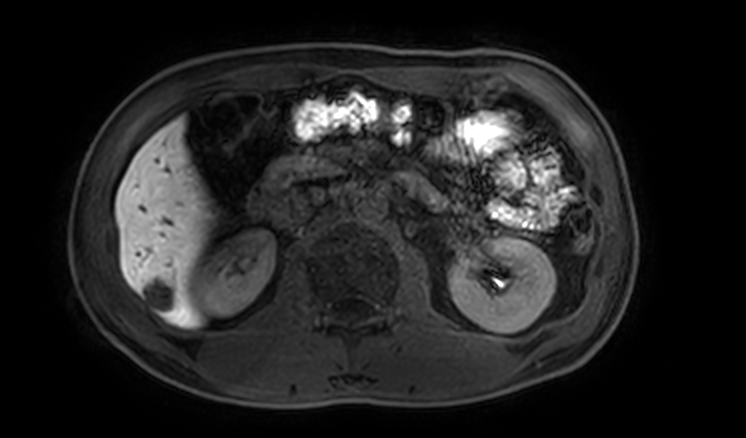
Gd-EOB-DTPA MRI, hepatobiliary phase, before liver resection, axial slice.
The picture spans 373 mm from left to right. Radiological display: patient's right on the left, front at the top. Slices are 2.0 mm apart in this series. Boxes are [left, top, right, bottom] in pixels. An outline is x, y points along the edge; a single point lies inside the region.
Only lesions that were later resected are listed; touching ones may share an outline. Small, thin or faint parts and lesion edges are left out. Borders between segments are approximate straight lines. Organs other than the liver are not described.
Segment V is seen at outline 168,122 185,130 187,163 205,182 213,198 213,223 217,225 201,244 195,263 120,265 116,211 120,184 142,146. Segment VI: outline 134,264 195,264 189,276 189,299 207,325 190,331 160,321 148,302 124,281 120,266. The liver lesion is seen at outline 152,280 163,280 173,288 175,292 175,303 171,309 167,311 158,311 148,305 144,297 144,288 146,284, lying in segment VI, measuring 18 mm on this slice, darker than the surrounding parenchyma.